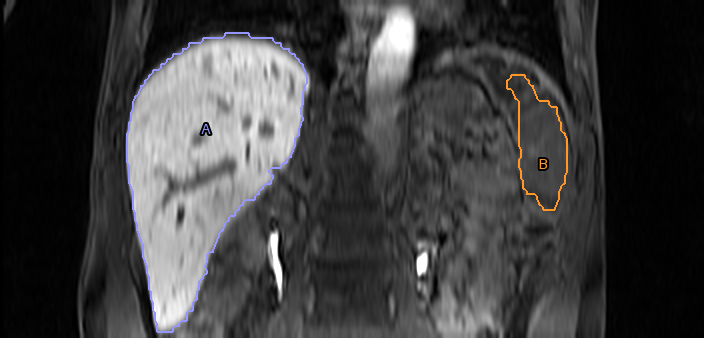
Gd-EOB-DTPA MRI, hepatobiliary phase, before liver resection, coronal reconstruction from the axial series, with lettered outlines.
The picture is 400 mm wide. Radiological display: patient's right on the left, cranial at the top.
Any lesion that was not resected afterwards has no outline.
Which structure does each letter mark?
A: liver
B: spleen